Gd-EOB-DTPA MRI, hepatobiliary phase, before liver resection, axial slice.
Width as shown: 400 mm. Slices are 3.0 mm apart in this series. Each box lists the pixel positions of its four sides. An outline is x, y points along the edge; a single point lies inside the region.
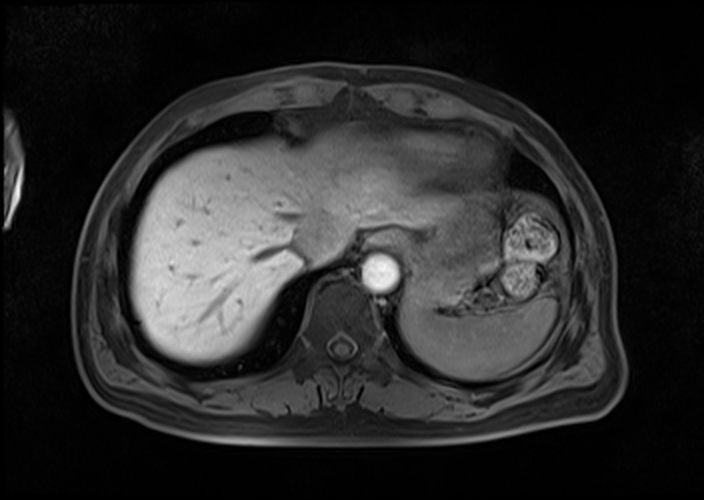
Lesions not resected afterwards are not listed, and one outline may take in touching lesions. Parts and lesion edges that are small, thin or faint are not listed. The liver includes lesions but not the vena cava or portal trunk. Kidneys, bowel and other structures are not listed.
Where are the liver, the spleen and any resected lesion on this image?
The liver occupies outline (326, 134) (355, 138) (389, 162) (412, 194) (451, 196) (455, 207) (421, 227) (354, 223) (349, 237) (323, 257) (302, 251) (294, 231) (289, 251) (301, 258) (301, 269) (279, 284) (261, 319) (233, 351) (205, 361) (160, 351) (140, 325) (132, 299) (134, 238) (152, 192) (202, 150) (301, 146). The spleen occupies left=402, top=298, right=553, bottom=375. The focal liver lesion occupies left=298, top=208, right=345, bottom=257, measuring 29 mm on this slice.